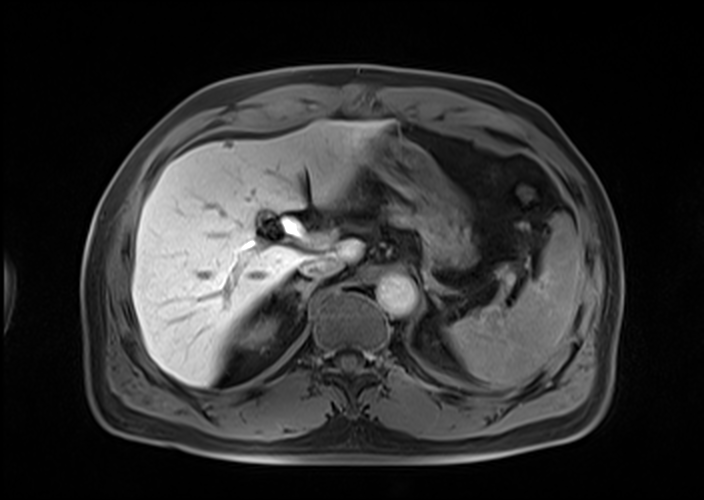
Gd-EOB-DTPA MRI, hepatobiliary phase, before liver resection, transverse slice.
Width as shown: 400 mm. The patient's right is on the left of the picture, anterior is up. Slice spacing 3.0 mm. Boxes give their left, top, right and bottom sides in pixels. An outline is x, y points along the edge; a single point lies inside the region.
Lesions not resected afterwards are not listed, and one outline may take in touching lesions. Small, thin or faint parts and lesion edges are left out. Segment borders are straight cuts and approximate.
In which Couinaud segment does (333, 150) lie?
Segment 3.
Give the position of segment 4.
Outline (286, 134) (295, 134) (305, 164) (305, 207) (267, 219) (260, 217) (194, 153) (206, 142) (269, 140).
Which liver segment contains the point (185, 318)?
Segment 7.
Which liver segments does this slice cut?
Segments 1, 3, 4, 7 and 8.